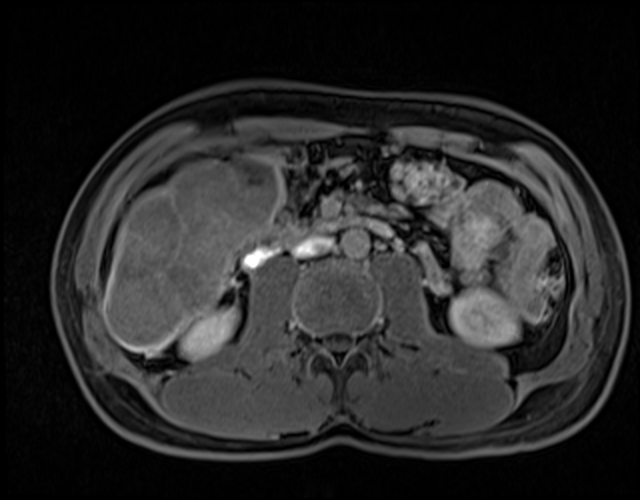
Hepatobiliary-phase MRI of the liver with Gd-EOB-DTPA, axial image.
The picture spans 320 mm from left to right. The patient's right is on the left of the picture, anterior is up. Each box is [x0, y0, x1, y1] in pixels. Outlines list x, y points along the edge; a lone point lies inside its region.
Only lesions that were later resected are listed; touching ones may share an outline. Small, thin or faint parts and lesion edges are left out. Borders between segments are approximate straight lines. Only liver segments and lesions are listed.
Anatomy and findings:
- Couinaud segment V: (187, 234)
- Couinaud segment VI: (141, 318)
- Liver lesion: [106, 156, 277, 349]; located in Couinaud segment V with extension into Couinaud segment VI; measuring 117 mm on this slice